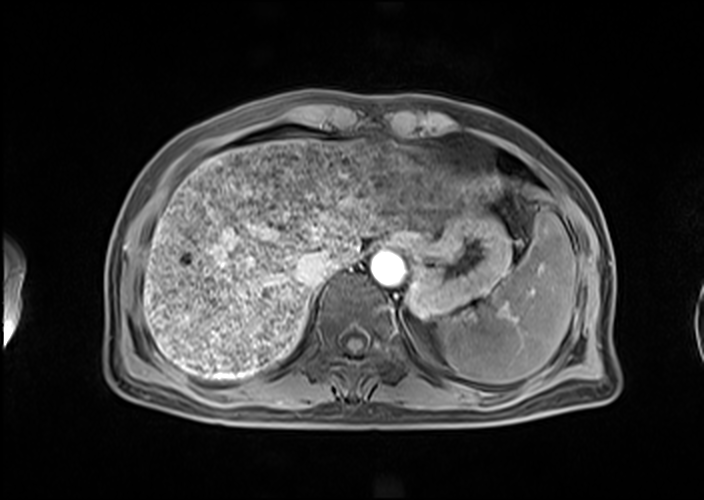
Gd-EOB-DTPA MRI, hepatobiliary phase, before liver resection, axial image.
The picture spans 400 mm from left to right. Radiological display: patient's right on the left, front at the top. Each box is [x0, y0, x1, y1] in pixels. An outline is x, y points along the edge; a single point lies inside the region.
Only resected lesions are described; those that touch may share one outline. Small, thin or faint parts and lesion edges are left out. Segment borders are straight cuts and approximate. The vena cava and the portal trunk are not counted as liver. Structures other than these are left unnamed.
The liver is seen at outline 302,140 342,150 389,144 432,168 489,180 491,191 427,225 372,229 349,240 349,253 302,249 293,273 296,282 307,284 309,299 299,339 289,353 245,379 180,369 158,349 144,317 156,226 180,182 208,158 238,146. Spleen: outline 544,218 559,226 569,254 567,309 559,335 543,359 519,375 470,375 446,359 438,332 460,320 477,324 480,332 486,329 482,322 490,306 526,271 536,226.
No lesion that was later resected is cut by this slice.